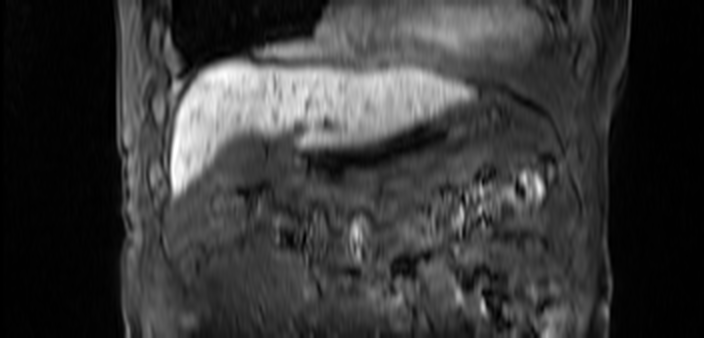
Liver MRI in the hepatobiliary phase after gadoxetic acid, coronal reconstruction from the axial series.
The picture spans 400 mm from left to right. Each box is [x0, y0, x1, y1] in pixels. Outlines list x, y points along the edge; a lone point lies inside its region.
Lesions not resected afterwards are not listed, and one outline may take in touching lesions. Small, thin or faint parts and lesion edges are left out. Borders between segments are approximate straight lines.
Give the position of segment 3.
[296, 116, 421, 147].
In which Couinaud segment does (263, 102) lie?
Segment 4.
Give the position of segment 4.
Outline 231,63 254,63 257,69 330,69 331,77 323,98 311,115 290,131 281,131 278,136 229,136 223,142 228,120.
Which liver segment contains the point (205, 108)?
Segment 8.
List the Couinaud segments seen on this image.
Segments 2, 3, 4, 5 and 8.
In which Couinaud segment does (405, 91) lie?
Segment 2.